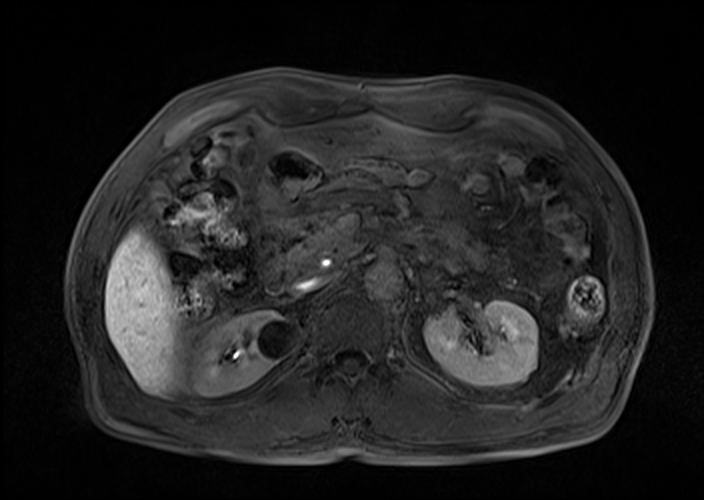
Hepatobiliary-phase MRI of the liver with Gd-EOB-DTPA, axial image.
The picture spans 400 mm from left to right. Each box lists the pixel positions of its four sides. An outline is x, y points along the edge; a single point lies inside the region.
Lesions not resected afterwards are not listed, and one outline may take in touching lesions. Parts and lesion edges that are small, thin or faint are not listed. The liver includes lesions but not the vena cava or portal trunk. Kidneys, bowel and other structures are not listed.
{"liver": "outline (130, 238) (143, 242) (159, 260) (173, 308) (171, 379) (167, 387) (157, 393) (146, 391) (136, 381) (116, 349) (106, 321) (110, 268) (116, 252)", "right paraspinal muscle group": "(293, 413)", "left paraspinal muscle group": "(409, 412)"}